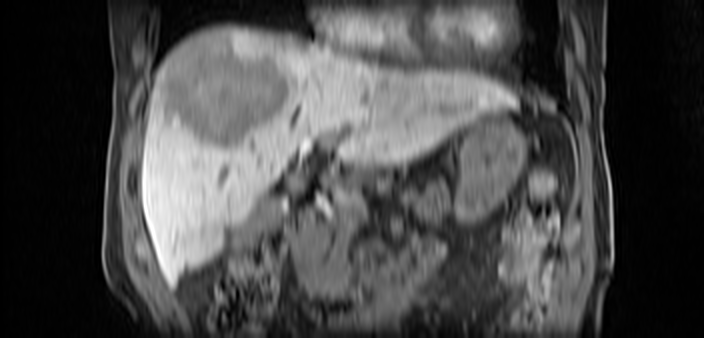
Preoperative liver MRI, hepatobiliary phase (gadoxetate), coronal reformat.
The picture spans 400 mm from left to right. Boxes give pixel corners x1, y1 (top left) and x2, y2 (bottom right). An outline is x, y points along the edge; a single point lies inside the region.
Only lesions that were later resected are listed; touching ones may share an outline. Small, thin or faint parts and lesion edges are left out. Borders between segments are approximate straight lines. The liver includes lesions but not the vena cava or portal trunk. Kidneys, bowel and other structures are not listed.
{"liver": "outline 209,21 302,32 307,42 320,42 337,58 372,63 375,69 478,69 512,90 519,109 501,105 483,110 404,163 343,163 338,149 352,135 348,126 315,136 308,147 289,154 273,188 245,220 225,228 219,252 183,268 169,284 146,220 144,149 160,64 175,42", "hepatic lesion": "outline 207,32 228,32 237,53 276,53 283,64 287,98 281,114 255,126 251,141 236,147 213,147 180,115 164,114 164,64 180,48 190,48 191,37; in S8; measuring 74 mm on this slice"}